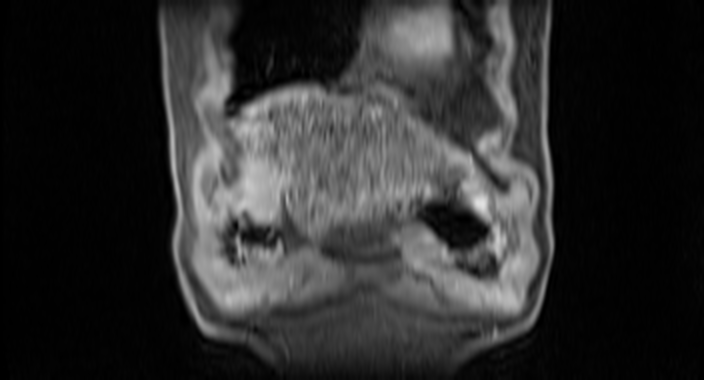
Liver MRI in the hepatobiliary phase after gadoxetic acid, coronal reformatted image.
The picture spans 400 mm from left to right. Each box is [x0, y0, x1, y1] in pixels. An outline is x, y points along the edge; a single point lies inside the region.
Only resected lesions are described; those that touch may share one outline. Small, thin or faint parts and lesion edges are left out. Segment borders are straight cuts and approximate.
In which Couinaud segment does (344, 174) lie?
Segment III.
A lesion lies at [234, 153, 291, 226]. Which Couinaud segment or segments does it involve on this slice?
Segment IV.
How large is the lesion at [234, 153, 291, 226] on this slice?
About 47 mm.
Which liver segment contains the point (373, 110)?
Segment II.
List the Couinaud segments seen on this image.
Segments II, III and IV.